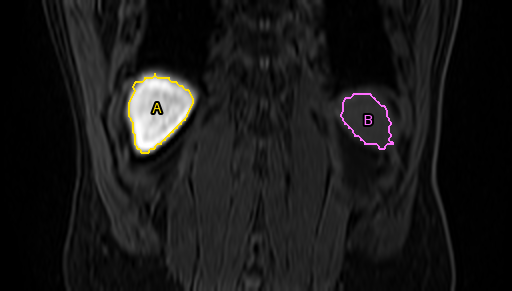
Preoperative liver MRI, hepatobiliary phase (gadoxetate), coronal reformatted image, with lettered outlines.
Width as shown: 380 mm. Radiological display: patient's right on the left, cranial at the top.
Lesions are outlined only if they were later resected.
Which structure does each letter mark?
A: liver
B: spleen